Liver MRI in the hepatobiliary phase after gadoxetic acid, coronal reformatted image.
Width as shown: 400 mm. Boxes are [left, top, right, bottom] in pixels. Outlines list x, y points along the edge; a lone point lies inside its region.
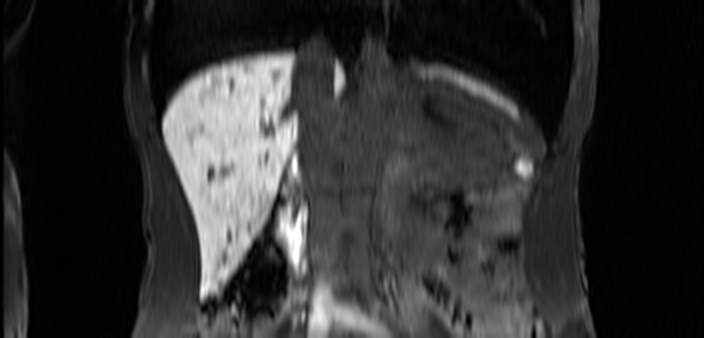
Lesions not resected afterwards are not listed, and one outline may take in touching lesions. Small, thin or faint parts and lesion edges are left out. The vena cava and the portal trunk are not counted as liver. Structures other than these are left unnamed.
The liver occupies [162, 53, 301, 295].
No resected lesion lies on this slice.